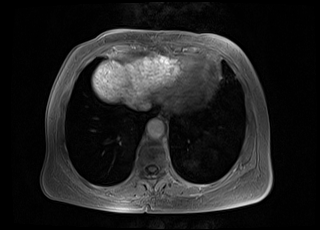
Hepatobiliary-phase MRI of the liver with Gd-EOB-DTPA: 6 axial images, cranial to caudal.
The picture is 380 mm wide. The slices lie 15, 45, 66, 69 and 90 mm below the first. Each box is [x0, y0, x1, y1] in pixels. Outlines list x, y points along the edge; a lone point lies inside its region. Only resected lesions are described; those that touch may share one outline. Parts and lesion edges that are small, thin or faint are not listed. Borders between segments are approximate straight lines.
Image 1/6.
Seen here: Couinaud segments II, IV and VIII.
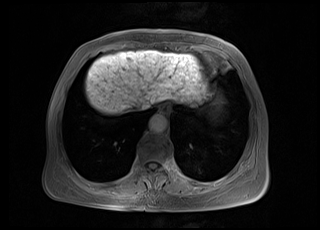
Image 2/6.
Seen here: Couinaud segments II, IV and VIII.
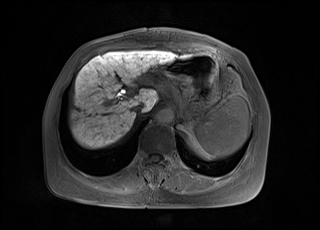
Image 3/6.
Seen here: Couinaud segments I, III, IV, VII and VIII.
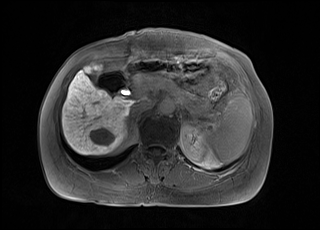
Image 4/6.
Seen here: Couinaud segments V and VI. Liver lesion at [89, 127, 115, 146], located in Couinaud segment VI, measuring 32 mm on this slice, hypointense relative to the liver.
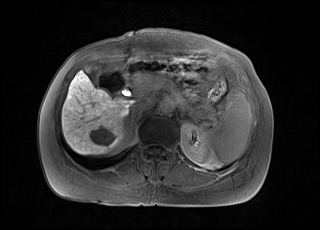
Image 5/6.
Seen here: Couinaud segments V and VI. Liver lesion at [89, 125, 116, 146], lying in Couinaud segment VI, measuring 34 mm on this slice, hypointense to the surrounding liver.
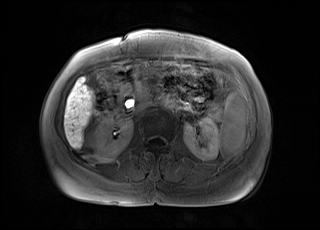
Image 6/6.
Seen here: the liver.
Impression: liver lesion in Couinaud segment VI, up to 34 mm across; later resected.